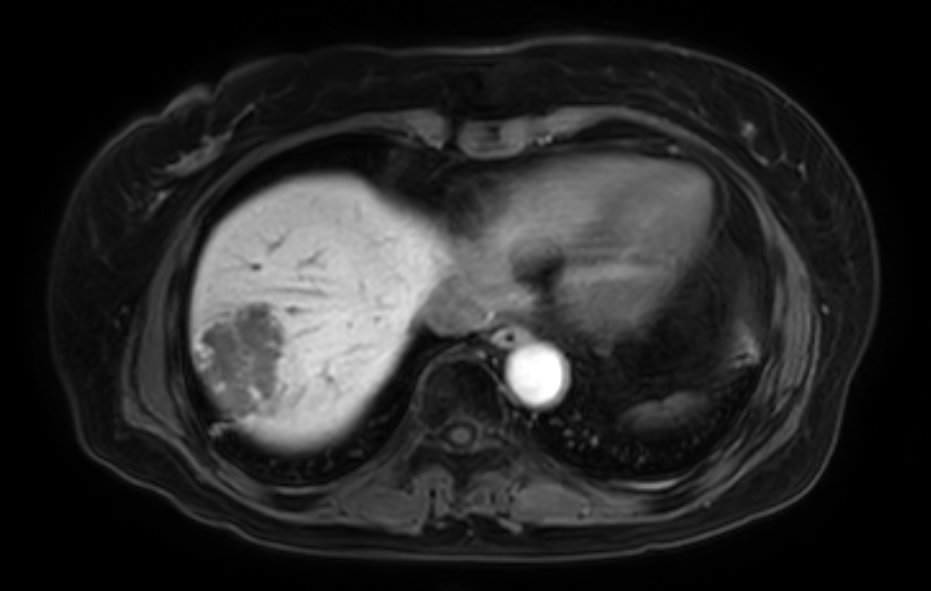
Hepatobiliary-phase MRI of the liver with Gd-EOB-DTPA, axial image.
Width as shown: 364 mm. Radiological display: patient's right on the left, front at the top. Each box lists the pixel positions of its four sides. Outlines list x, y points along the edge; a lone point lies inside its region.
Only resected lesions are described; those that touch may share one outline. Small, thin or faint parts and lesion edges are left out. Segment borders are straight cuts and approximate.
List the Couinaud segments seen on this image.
Segments II, IV, VII and VIII.
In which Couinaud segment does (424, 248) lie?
Segment II.
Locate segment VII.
Outline (411, 333) (357, 422) (337, 442) (313, 451) (282, 451) (248, 439) (199, 381).
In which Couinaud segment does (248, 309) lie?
Segment VIII.
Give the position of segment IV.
Outline (322, 172) (352, 172) (369, 181) (415, 306) (211, 233) (226, 214) (248, 199) (293, 178).
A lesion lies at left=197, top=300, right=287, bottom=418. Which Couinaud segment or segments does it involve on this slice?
Segment VIII with extension into segment VII.
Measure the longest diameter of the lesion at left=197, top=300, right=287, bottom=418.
About 48 mm.
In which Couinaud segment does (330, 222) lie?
Segment IV.